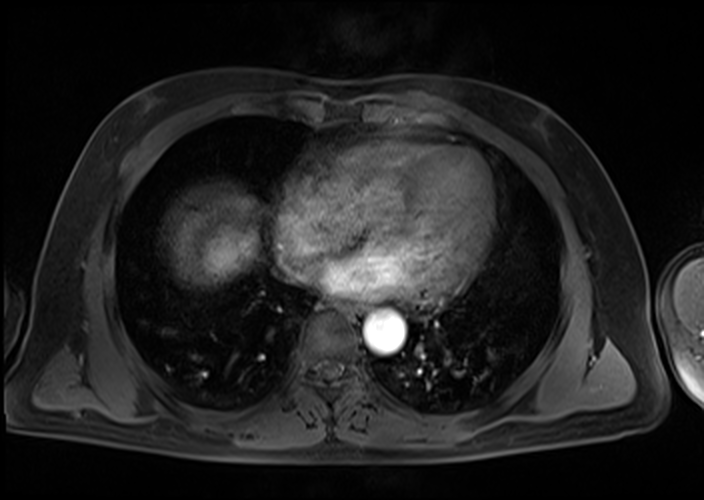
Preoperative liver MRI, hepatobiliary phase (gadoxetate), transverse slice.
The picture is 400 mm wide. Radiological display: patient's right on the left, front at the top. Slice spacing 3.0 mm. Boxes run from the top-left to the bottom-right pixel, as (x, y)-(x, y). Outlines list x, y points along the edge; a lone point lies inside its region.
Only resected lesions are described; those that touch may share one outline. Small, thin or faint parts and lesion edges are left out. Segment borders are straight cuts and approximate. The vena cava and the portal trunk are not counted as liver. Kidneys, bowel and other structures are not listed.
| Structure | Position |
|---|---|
| liver | (222, 263) |
No resected lesion lies on this slice.